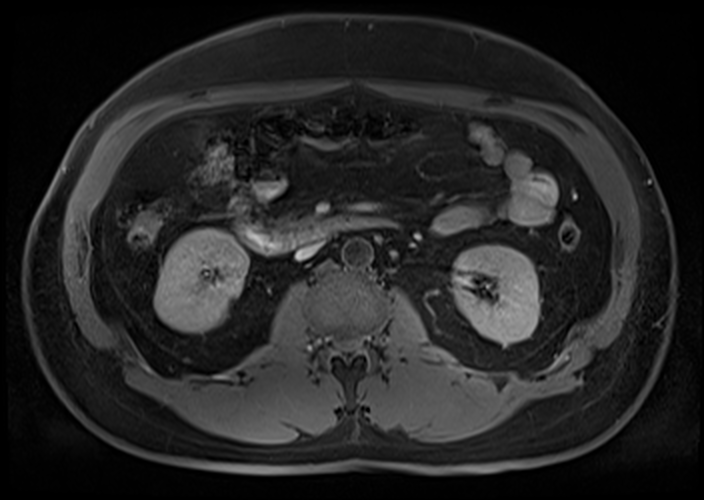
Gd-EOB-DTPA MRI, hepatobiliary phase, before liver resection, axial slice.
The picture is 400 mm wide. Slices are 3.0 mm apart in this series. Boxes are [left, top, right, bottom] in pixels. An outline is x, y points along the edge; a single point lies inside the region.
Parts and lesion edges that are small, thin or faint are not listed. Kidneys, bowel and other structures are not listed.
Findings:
- Right paraspinal muscle group: outline 290,366 305,366 318,376 333,374 341,382 343,403 335,410 335,425 321,433 300,429 297,437 285,443 256,443 204,429 186,407 186,400 198,390 249,386 270,370
- Left paraspinal muscle group: outline 410,362 432,370 461,374 478,382 491,382 497,394 497,407 479,425 461,431 414,435 405,427 380,425 372,417 372,408 358,399 358,384 376,374 389,380 396,366 409,366